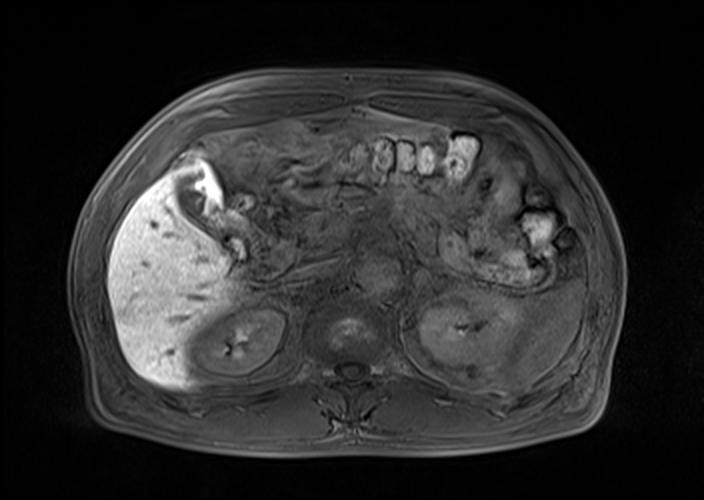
Gadoxetic acid (Gd-EOB-DTPA) enhanced liver MRI, hepatobiliary phase, transverse slice.
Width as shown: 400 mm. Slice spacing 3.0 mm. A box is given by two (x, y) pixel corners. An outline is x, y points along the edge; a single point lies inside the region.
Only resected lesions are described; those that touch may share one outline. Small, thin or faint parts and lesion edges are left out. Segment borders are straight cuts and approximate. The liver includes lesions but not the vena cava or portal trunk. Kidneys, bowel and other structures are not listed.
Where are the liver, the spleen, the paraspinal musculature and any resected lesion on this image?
The liver lies at (108, 176)-(235, 387). The spleen is seen at (510, 284)-(581, 381). The right paraspinal musculature lies at (300, 420). Left paraspinal musculature: (412, 415).
No resected lesion lies on this slice.